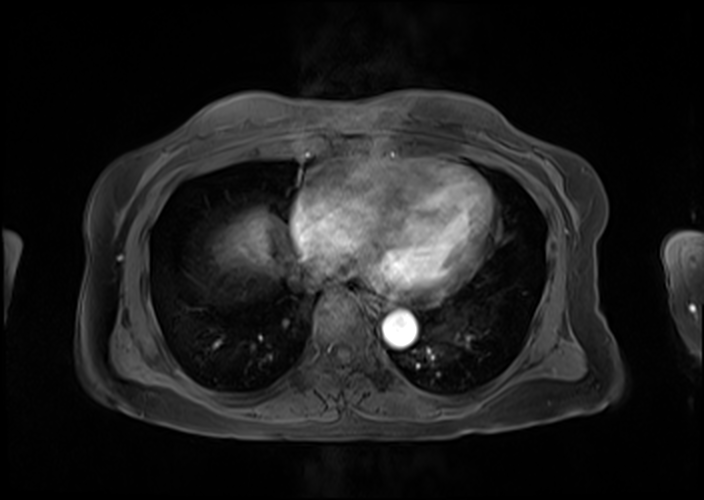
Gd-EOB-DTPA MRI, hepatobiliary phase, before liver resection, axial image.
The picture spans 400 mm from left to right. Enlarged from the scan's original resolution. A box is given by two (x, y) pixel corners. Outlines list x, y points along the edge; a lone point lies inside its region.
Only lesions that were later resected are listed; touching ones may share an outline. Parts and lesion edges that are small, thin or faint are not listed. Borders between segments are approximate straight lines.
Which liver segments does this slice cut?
Segments IV and VIII.